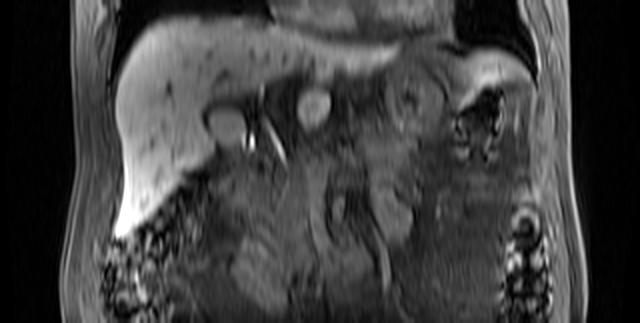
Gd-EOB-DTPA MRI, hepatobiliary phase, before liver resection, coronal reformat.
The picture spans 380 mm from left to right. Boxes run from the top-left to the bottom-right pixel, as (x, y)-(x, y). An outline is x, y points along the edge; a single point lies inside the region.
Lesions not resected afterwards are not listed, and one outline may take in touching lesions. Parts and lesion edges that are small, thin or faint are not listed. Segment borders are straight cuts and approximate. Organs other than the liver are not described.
Segment 1: outline (315, 85) (321, 86) (329, 97) (329, 109) (318, 125) (303, 125) (298, 114) (298, 102) (302, 92). Segment 2 lies at outline (295, 30) (301, 35) (316, 35) (318, 40) (340, 40) (342, 45) (396, 45) (397, 54) (376, 70) (360, 70) (358, 75) (345, 75) (340, 70) (328, 80) (315, 80) (309, 70) (294, 69). Segment 4 is seen at outline (235, 20) (260, 20) (263, 25) (280, 25) (283, 30) (292, 30) (291, 74) (279, 75) (276, 80) (269, 80) (262, 90) (251, 90) (248, 95) (234, 95) (232, 66). Segment 5 is seen at outline (116, 101) (207, 101) (201, 119) (213, 142) (211, 155) (205, 155) (190, 171) (182, 171) (179, 180) (147, 213) (141, 225) (127, 231) (124, 236) (117, 236) (114, 230) (120, 225) (124, 200) (124, 157) (116, 119). Segment 8 occupies outline (167, 15) (231, 16) (233, 95) (227, 95) (224, 100) (116, 100) (130, 51) (149, 25) (155, 20) (164, 20).
No lesion that was later resected is cut by this slice.